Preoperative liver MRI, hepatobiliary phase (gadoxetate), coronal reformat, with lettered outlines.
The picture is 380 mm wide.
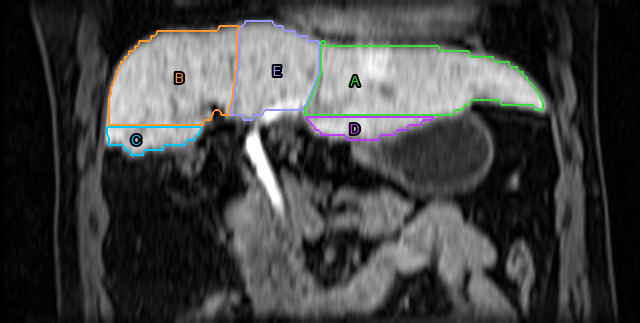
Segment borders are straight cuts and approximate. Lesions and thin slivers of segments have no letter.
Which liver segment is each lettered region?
A: segment 2
B: segment 8
C: segment 5
D: segment 3
E: segment 4